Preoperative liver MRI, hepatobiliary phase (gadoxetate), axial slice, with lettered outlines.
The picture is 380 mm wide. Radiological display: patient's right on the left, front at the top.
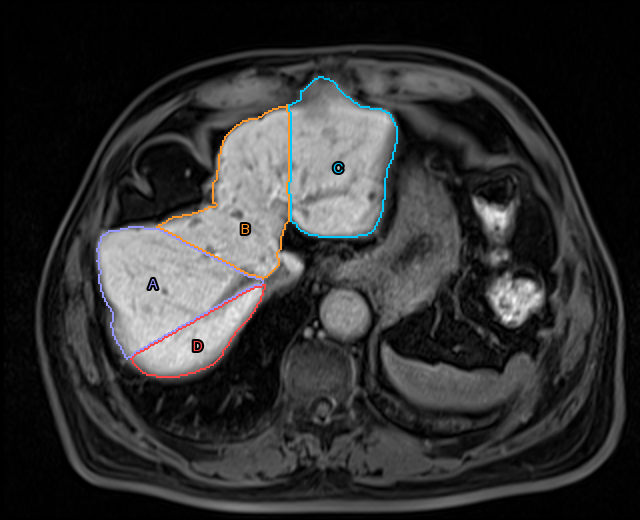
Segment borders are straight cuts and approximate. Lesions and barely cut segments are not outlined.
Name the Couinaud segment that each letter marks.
A: segment VIII (right anterior section, superior)
B: segment IV (left medial section)
C: segment II (left lateral section, superior)
D: segment VII (right posterior section, superior)